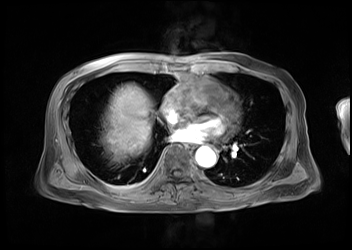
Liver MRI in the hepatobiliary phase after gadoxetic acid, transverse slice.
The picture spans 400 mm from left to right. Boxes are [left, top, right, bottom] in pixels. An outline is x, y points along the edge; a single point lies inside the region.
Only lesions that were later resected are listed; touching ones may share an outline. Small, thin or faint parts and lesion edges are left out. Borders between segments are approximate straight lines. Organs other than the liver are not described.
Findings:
- Segment VII: outline 143,144 149,144 138,154 137,154 134,156 132,156 131,157 129,157 126,159 122,159 121,160 116,159 115,158 108,155 104,149 106,149 107,148 124,147 125,146 142,145
- Segment VIII: outline 127,83 134,83 140,86 153,103 154,119 151,126 149,143 103,148 100,142 100,124 102,115 115,88
- Lesion: outline 127,85 136,85 144,94 150,125 140,140 122,148 113,146 108,142 117,128 115,120 116,97; lying in segment VIII; 75 mm across on this slice